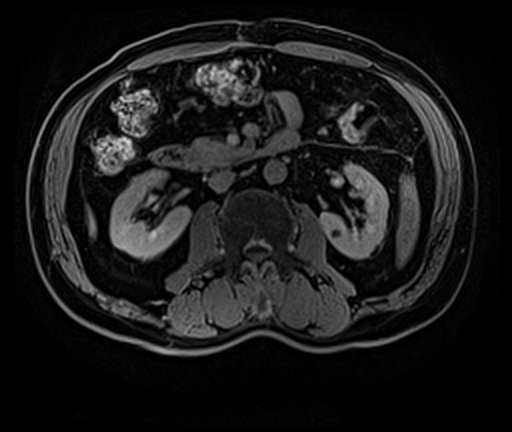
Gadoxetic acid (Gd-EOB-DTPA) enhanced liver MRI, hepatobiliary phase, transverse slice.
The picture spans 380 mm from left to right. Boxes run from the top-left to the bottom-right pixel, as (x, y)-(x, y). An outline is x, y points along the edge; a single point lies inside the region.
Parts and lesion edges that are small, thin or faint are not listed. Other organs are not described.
Spleen: (394, 178)-(415, 261).